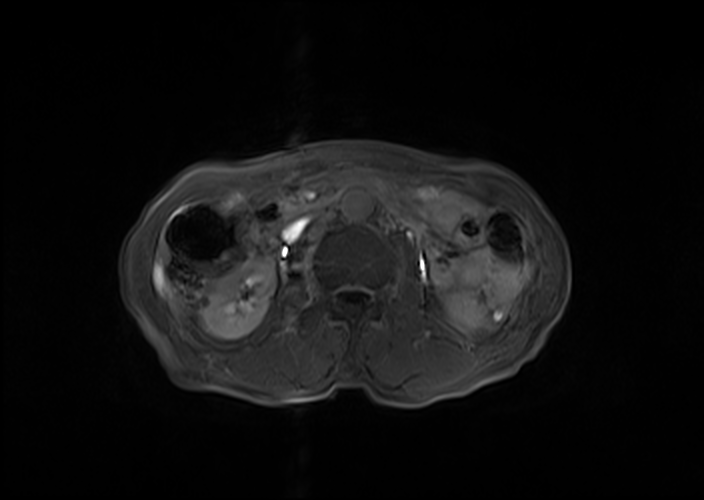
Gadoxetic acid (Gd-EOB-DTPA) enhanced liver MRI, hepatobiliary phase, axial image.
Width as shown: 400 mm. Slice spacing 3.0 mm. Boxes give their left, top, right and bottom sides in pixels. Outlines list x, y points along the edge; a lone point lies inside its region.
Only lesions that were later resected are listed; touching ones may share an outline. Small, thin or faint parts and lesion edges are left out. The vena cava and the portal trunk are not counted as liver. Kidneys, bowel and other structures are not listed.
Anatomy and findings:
- Right paraspinal muscle group (erector spinae): (302, 360)
- Left paraspinal muscle group (erector spinae): left=358, top=312, right=475, bottom=391